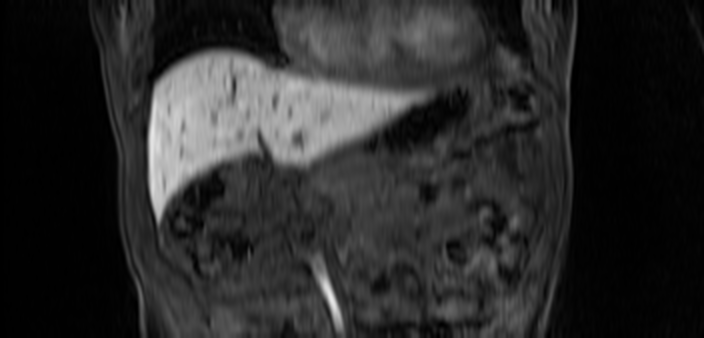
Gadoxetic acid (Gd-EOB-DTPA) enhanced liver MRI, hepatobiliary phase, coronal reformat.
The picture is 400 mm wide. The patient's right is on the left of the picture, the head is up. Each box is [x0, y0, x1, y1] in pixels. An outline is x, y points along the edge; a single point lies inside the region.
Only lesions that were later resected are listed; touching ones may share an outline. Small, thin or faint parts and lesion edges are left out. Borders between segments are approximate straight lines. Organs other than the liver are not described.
Segment 2 is seen at (331, 105). Segment 3: (296, 145). Segment 4 lies at (216, 106). Segment 5 lies at (164, 171).
No resected lesion lies on this slice.